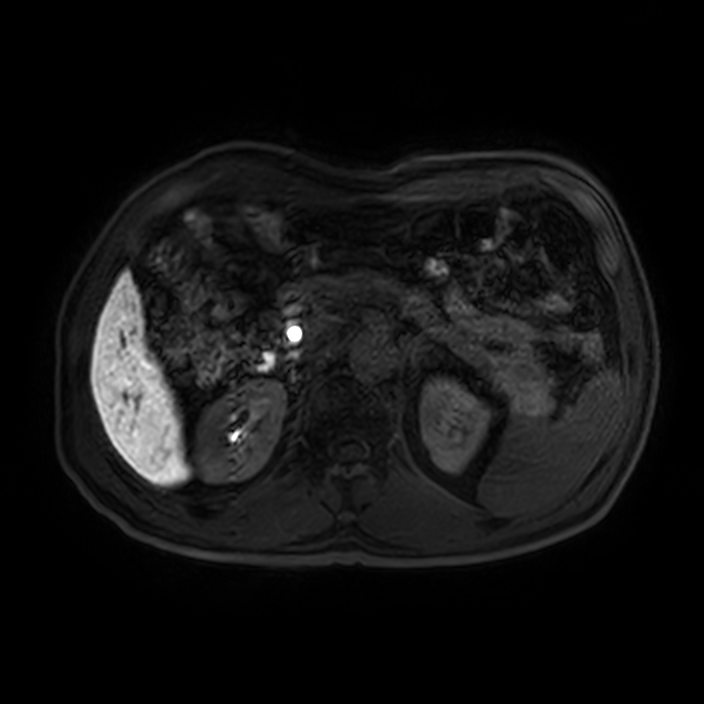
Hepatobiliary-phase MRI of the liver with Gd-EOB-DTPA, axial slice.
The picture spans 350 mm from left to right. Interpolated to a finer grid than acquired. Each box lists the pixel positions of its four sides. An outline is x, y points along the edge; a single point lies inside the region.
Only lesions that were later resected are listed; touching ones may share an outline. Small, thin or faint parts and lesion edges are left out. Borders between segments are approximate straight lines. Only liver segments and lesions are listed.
Segment V is seen at outline (124, 272) (133, 276) (137, 286) (153, 365) (165, 381) (159, 389) (96, 401) (92, 385) (94, 344) (106, 304) (116, 289) (118, 276). Segment VI occupies outline (160, 388) (171, 402) (187, 468) (187, 475) (173, 483) (156, 483) (136, 471) (112, 443) (98, 409) (102, 400).
No lesion that was later resected is cut by this slice.